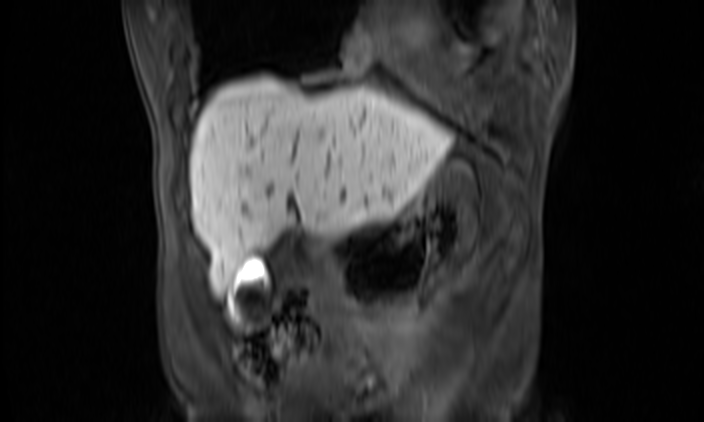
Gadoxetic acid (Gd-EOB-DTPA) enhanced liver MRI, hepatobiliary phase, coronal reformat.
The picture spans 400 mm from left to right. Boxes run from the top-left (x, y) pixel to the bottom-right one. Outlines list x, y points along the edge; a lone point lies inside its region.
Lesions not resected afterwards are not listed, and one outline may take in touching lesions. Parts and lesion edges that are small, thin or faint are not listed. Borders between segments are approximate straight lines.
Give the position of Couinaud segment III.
Outline 309,158 442,158 443,162 435,164 425,180 423,193 415,194 388,221 372,221 360,231 349,231 346,236 335,236 332,242 327,242 324,236 311,236 298,214 296,196.
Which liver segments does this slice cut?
Couinaud segments II, III, IV, V and VIII.
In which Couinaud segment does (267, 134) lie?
Couinaud segment IV.
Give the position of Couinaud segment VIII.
Outline 209,100 219,101 221,177 219,184 190,184 188,154 194,146 196,127.